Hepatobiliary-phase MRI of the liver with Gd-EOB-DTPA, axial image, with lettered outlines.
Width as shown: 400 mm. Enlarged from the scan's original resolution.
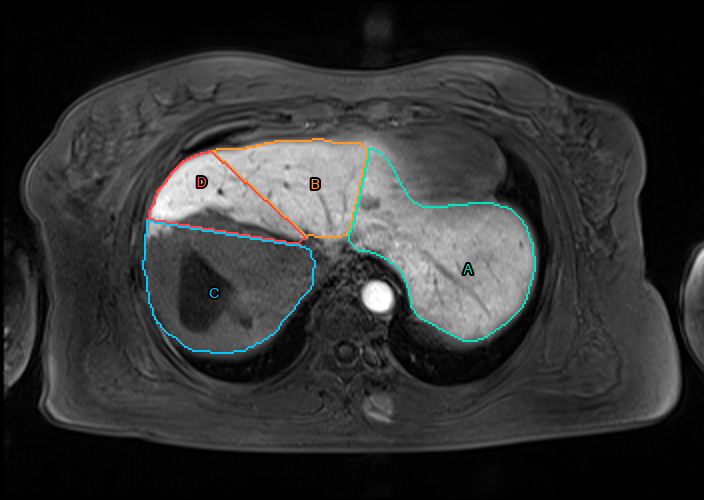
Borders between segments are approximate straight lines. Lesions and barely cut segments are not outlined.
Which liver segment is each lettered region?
A: segment II (left lateral section, superior)
B: segment IV (left medial section)
C: segment VII (right posterior section, superior)
D: segment VIII (right anterior section, superior)